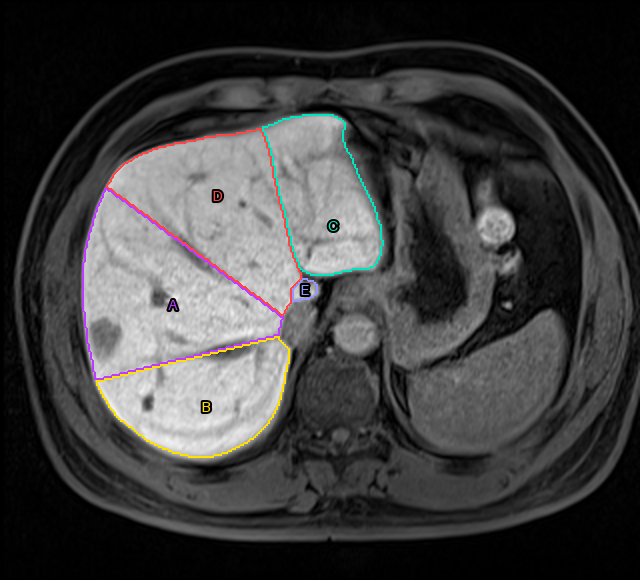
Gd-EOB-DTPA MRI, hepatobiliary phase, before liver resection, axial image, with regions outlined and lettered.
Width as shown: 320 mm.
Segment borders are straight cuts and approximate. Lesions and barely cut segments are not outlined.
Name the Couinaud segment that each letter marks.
A: segment VIII
B: segment VII
C: segment II
D: segment IV
E: segment I